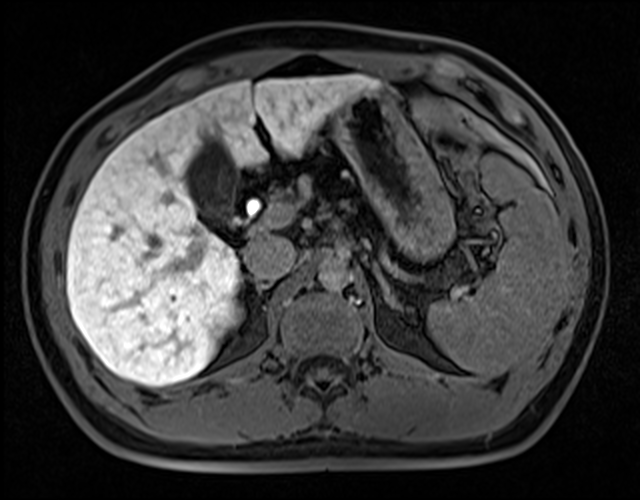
Hepatobiliary-phase MRI of the liver with Gd-EOB-DTPA, axial image.
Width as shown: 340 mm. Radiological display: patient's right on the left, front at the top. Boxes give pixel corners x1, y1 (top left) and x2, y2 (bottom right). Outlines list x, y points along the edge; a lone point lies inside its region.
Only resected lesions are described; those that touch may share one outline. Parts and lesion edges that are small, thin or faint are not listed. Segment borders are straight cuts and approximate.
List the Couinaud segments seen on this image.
S3, S4, S5 and S6.
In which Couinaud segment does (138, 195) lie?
S5.
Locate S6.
Outline 70,240 231,250 237,262 231,317 215,334 207,363 185,379 161,385 142,383 112,371 92,349 72,317 68,299.
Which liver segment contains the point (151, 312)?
S6.
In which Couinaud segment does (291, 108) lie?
S3.